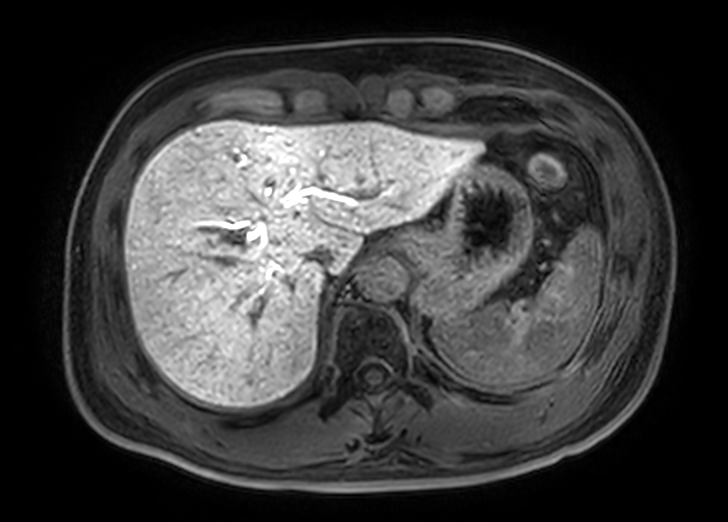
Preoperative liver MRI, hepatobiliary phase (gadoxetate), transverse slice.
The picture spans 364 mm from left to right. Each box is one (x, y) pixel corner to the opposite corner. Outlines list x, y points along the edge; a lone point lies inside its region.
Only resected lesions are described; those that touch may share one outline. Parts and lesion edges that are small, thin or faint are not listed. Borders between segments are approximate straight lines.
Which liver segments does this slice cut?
Segments I, II, IV, VII and VIII.
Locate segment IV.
Outline 224,120 281,128 309,233 282,219 275,207 254,203 166,149 186,132.
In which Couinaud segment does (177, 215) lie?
Segment VIII.
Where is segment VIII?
Outline 164,148 257,204 244,205 225,220 223,239 230,246 240,250 265,246 270,241 272,224 281,218 311,236 313,247 309,253 283,259 128,271 124,238 130,200 142,172.